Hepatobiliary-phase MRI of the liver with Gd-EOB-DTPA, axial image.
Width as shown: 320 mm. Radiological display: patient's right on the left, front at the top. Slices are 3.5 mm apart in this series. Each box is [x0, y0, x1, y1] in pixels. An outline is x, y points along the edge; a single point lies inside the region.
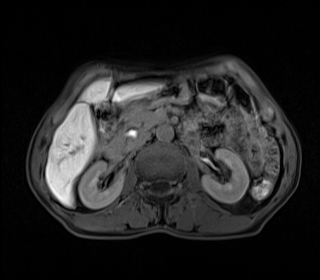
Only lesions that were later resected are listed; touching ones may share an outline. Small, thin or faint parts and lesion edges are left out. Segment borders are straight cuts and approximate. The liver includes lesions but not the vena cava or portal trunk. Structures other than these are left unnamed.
{"liver": "outline 102,77 108,77 111,80 103,98 97,102 89,104 94,123 92,156 89,164 74,182 74,208 72,209 55,196 46,182 49,151 56,130 65,120 68,112 79,99 82,92 95,80 and box [111, 82, 163, 101]", "right paraspinal musculature": "[75, 202, 156, 229]", "left paraspinal musculature": "[167, 196, 248, 230]"}
This slice passes through no resected lesion.